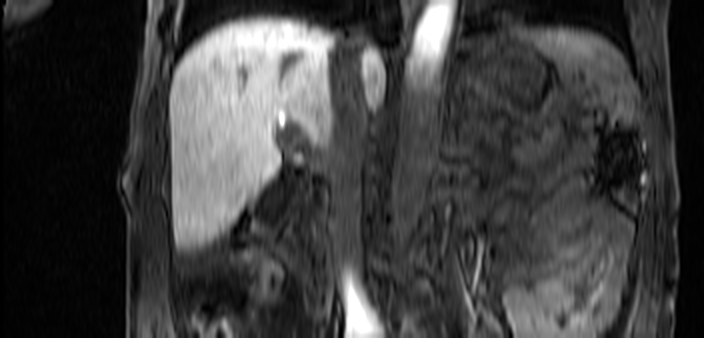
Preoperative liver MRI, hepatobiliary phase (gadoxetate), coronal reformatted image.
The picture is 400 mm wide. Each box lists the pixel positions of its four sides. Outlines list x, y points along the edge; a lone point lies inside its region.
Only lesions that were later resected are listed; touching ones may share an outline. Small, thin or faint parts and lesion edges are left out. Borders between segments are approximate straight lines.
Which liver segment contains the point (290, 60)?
Segment VII.
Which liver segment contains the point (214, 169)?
Segment V.
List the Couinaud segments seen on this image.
Segments I, V, VI, VII and VIII.
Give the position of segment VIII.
Outline (205, 32) (217, 48) (229, 48) (226, 57) (217, 59) (223, 64) (217, 70) (223, 85) (266, 90) (257, 96) (267, 101) (261, 111) (326, 116) (325, 126) (172, 126) (172, 75).
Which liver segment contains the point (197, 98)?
Segment VIII.